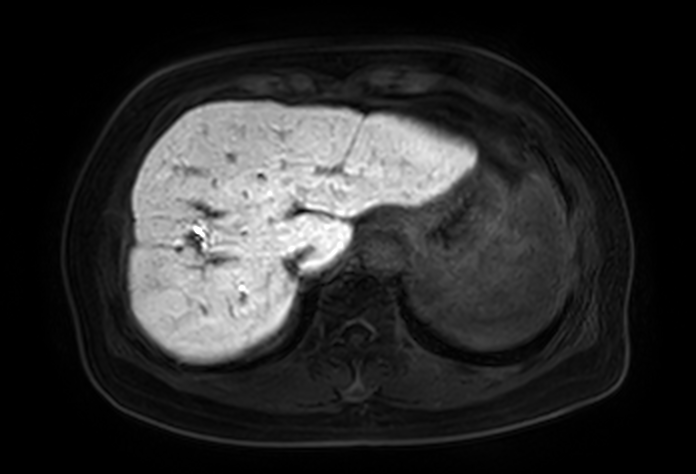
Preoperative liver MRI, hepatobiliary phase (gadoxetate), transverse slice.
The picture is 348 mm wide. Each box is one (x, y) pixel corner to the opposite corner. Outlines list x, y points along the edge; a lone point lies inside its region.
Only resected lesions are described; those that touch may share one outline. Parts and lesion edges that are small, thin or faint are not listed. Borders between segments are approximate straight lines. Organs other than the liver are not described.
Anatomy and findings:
- S1: (325, 237)
- S2: (348, 163)
- S4: (243, 157)
- S7: (201, 307)
- S8: (165, 226)
No lesion that was later resected is cut by this slice.